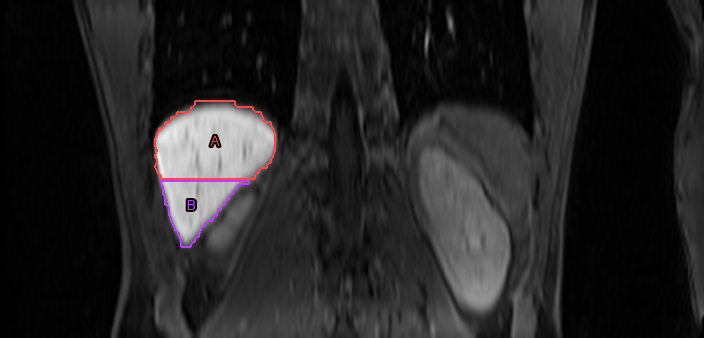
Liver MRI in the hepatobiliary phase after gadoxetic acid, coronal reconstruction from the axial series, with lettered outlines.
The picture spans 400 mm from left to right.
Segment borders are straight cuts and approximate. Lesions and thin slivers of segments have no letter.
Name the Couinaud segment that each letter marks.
A: Couinaud segment VII
B: Couinaud segment VI